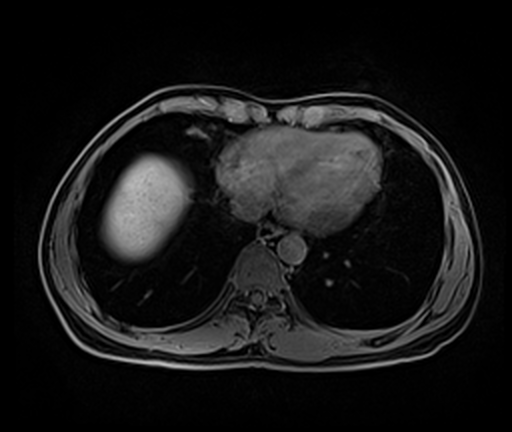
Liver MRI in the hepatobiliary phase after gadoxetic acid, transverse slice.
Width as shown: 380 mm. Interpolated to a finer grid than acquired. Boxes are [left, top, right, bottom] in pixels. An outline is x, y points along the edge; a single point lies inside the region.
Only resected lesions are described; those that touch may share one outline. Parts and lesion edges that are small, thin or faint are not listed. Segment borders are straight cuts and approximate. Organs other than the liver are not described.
Anatomy and findings:
- Segment VII: (131, 247)
- Segment VIII: (148, 195)
This slice passes through no resected lesion.